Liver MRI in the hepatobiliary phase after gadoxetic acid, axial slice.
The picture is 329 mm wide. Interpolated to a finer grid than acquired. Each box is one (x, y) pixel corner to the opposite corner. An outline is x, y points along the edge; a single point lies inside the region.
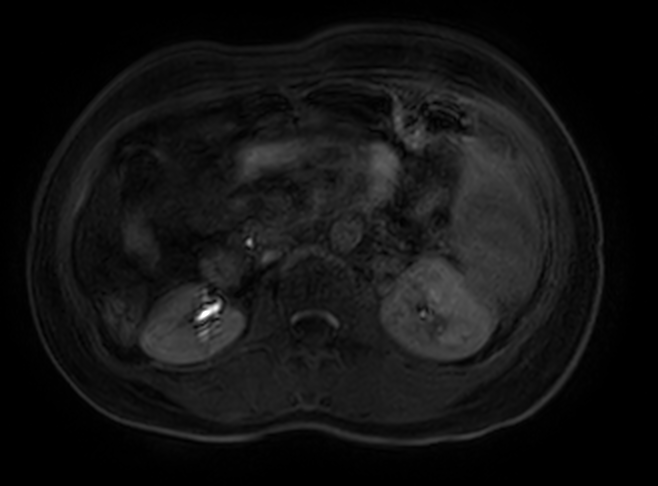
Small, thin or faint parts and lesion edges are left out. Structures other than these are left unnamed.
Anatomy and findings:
- Spleen: outline 472,164 495,164 507,170 527,200 531,239 537,250 537,275 529,295 517,303 500,299 496,290 470,269 460,249 456,235 456,190